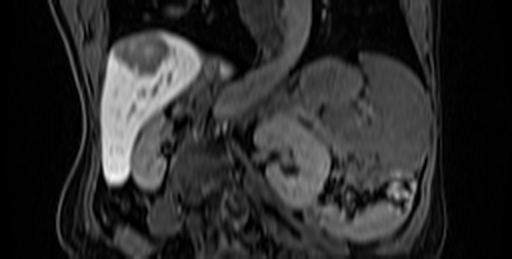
Liver MRI in the hepatobiliary phase after gadoxetic acid, coronal reformatted image.
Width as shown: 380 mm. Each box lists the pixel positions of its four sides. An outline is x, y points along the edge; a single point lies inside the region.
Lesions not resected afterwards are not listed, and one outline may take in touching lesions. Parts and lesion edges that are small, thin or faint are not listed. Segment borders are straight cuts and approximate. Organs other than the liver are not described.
{"segment VI": "(121, 120)", "segment VII": "(148, 66)", "lesion": "left=116, top=28, right=171, bottom=76; located in segment VII; 42 mm across on this slice; hypointense relative to the liver"}